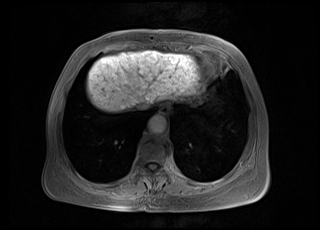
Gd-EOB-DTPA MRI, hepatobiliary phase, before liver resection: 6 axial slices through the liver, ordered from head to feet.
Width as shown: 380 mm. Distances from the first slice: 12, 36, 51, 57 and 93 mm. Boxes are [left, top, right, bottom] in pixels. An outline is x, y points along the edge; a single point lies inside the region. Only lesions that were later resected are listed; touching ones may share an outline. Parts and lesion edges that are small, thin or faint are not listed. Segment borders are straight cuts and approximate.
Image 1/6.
Cuts segments II, IV and VIII.
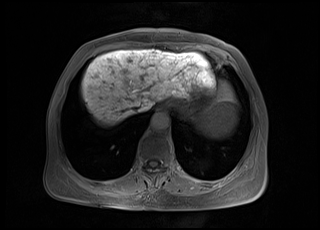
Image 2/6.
Cuts segments I, II, IV, VII and VIII.
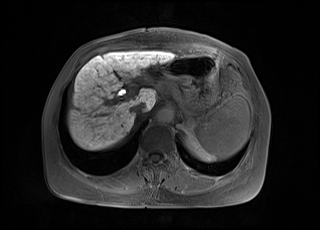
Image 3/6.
Cuts segments I, III, IV, V and VI.
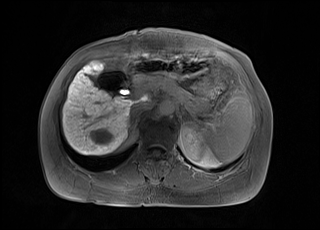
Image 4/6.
Cuts segments IV, V and VI. Lesion at [90, 127, 113, 148], located in segment VI, measuring 30 mm on this slice, hypointense relative to the liver.
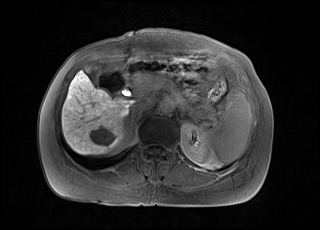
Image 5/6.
Cuts segments V and VI. Lesion at [89, 125, 116, 146], lying in segment VI, measuring 34 mm on this slice, hypointense relative to the liver.
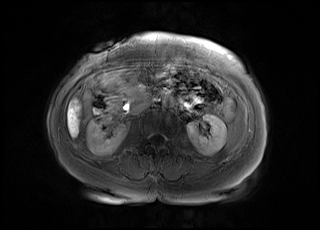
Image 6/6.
Cuts the liver.
Impression: lesion in segment VI, up to 34 mm across; later resected.